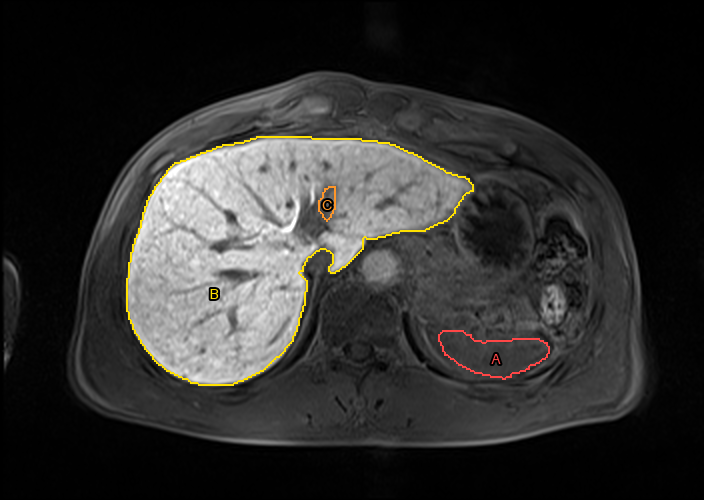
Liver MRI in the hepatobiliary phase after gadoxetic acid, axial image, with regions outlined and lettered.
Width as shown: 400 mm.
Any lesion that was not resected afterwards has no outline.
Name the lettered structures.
A: spleen
B: liver
C: liver lesion (later resected)